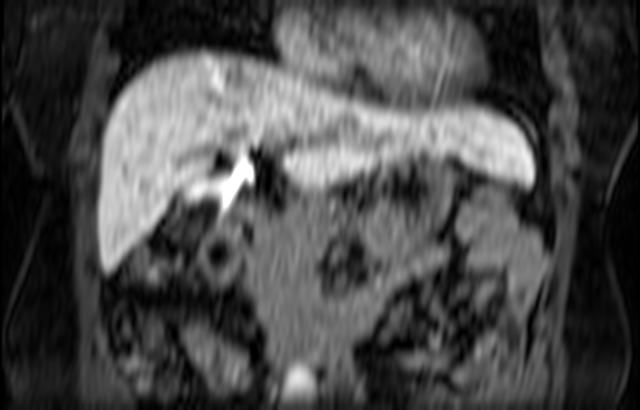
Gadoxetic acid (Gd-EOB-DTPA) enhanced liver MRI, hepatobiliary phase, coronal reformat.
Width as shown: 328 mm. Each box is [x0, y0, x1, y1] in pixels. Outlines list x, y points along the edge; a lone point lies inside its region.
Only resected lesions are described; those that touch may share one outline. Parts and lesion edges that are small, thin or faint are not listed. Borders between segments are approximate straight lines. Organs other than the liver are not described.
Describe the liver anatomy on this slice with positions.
Segment 2 is seen at outline 335,95 348,96 351,103 378,103 381,109 496,109 499,116 510,116 519,124 533,145 531,156 429,156 426,149 417,149 414,156 282,156 283,150 296,150 312,135 318,97. Segment 3: [280, 157, 387, 190] and [460, 157, 537, 190]. Segment 4 is seen at outline 250,55 255,62 276,62 275,75 310,75 313,82 326,82 335,94 317,97 311,135 296,149 251,149 246,163 231,163 228,151 250,114 246,107 252,80 252,69 246,66. Segment 5: outline 103,157 217,158 213,169 198,183 178,184 173,196 167,199 167,217 157,220 148,238 131,245 112,272 103,272 98,258. Segment 8 is seen at [100, 48, 251, 157].
No resected lesion lies on this slice.